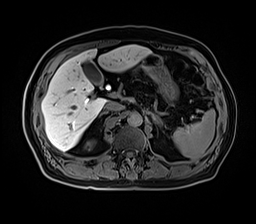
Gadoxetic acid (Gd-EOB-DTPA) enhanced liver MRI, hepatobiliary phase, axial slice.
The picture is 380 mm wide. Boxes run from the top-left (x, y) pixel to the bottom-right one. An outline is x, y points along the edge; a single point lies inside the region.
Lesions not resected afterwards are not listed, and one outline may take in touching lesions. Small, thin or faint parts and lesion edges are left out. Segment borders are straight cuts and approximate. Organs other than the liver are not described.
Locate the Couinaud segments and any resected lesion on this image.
S3 lies at outline 133,44 145,47 149,49 151,52 143,57 132,66 121,71 108,70 99,63 98,59 102,54 107,53 122,46. S4 is seen at outline 91,49 96,49 95,55 90,59 86,59 80,62 79,64 84,75 93,86 93,88 92,88 66,61 71,58 73,58 75,56. S5 is seen at outline 65,62 66,62 92,89 86,96 87,100 93,101 98,98 104,99 105,101 102,106 64,106 53,104 42,105 42,102 48,91 52,78 57,70. S6 is seen at outline 45,105 64,107 94,106 101,107 101,108 95,117 80,134 75,144 66,150 62,150 54,145 47,135 45,127 45,118 42,110 42,106.
No lesion that was later resected is cut by this slice.